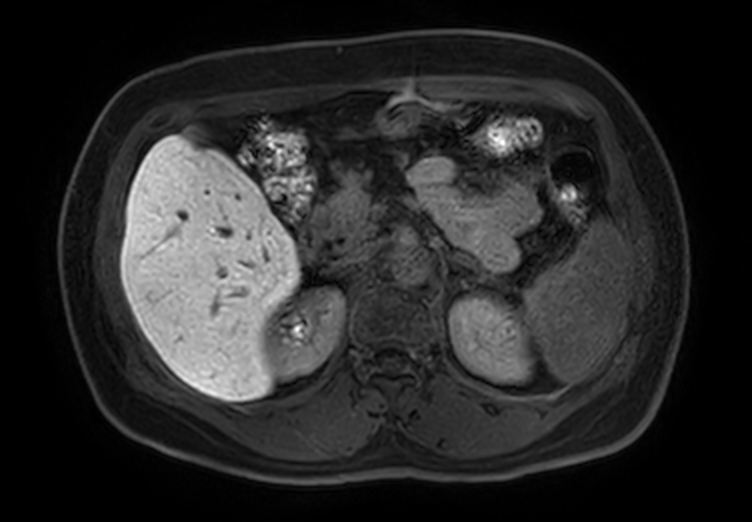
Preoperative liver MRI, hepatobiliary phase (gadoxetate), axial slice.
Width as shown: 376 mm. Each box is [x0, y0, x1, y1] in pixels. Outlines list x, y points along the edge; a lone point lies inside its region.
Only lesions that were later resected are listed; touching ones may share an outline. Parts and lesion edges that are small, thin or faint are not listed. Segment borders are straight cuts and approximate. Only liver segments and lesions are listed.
{"segment V (right anterior section, inferior)": "[122, 124, 297, 275]", "segment VI (right posterior section, inferior)": "[122, 274, 297, 399]", "hepatic lesion": "[182, 124, 207, 149]; lying in segment V; measuring 16 mm on this slice; hypointense relative to the liver"}